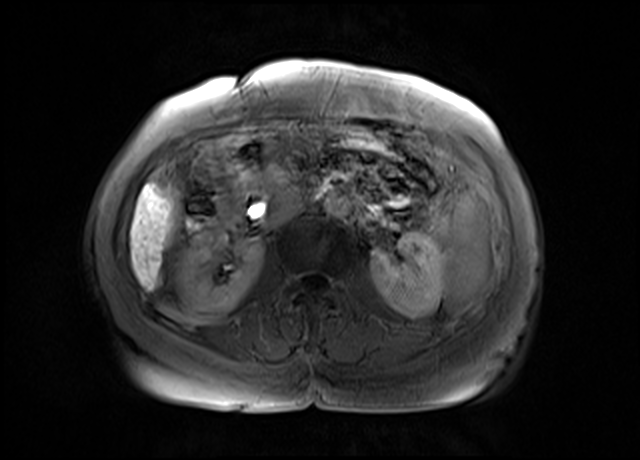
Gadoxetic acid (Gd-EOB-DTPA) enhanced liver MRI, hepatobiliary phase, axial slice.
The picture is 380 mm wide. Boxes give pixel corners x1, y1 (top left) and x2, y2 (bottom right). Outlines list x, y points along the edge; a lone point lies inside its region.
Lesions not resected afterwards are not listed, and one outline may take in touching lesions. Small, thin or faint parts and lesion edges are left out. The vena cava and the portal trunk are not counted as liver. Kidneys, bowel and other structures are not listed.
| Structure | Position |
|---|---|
| liver | outline 146,186 153,188 169,204 167,233 161,246 155,283 151,287 140,281 132,261 132,226 138,200 |
| spleen | outline 466,192 475,192 485,206 491,271 475,303 465,313 454,315 446,309 448,252 456,202 |
| right paraspinal muscle group | outline 252,314 268,322 285,320 297,328 297,349 281,361 264,361 255,355 249,361 240,361 216,351 196,333 198,328 222,322 235,324 240,318 |
| left paraspinal muscle group | (366, 339) |